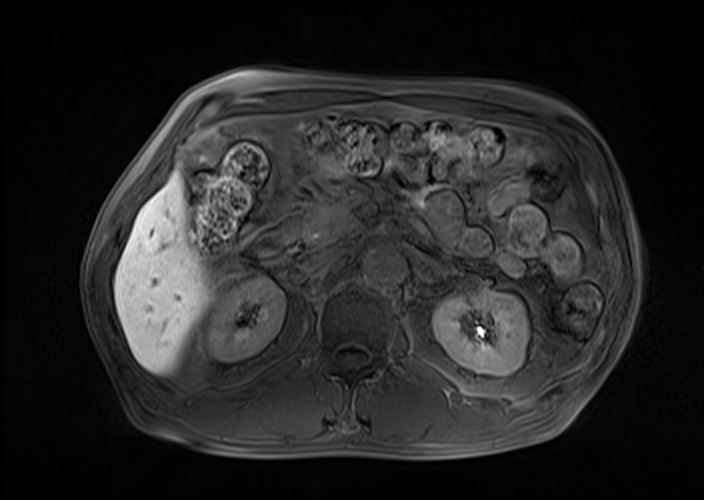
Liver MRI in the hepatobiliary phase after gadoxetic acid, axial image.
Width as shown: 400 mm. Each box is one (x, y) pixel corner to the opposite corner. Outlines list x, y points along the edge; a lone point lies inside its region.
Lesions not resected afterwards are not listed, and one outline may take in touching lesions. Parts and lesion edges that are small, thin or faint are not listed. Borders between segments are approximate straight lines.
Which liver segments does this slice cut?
Segments V and VI.
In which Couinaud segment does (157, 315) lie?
Segment VI.
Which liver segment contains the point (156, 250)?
Segment V.